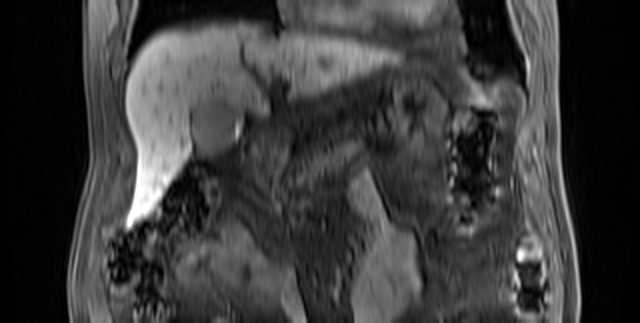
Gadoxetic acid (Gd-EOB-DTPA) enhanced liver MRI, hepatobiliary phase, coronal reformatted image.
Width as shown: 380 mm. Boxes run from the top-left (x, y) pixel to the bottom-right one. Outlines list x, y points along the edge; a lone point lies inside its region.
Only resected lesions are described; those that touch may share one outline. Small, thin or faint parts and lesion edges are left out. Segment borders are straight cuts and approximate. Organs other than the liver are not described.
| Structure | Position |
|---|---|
| Couinaud segment II | outline 289,30 295,35 346,35 348,40 366,40 370,50 396,50 401,59 398,65 382,65 380,70 370,70 368,75 355,75 352,80 289,80 |
| Couinaud segment III | outline 292,81 341,81 341,84 331,85 328,90 319,90 316,95 293,95 |
| Couinaud segment IV | outline 211,20 246,20 269,35 287,31 287,75 275,75 263,82 261,94 267,102 264,115 258,110 243,110 240,105 225,105 222,100 202,105 200,26 |
| Couinaud segment V | outline 126,101 201,101 201,105 193,105 189,112 191,150 187,160 163,188 159,200 153,203 147,215 137,216 132,226 126,223 134,205 138,147 126,114 |
| Couinaud segment VIII | outline 161,30 199,30 201,100 126,100 128,77 134,61 152,36 |
This slice passes through no resected lesion.